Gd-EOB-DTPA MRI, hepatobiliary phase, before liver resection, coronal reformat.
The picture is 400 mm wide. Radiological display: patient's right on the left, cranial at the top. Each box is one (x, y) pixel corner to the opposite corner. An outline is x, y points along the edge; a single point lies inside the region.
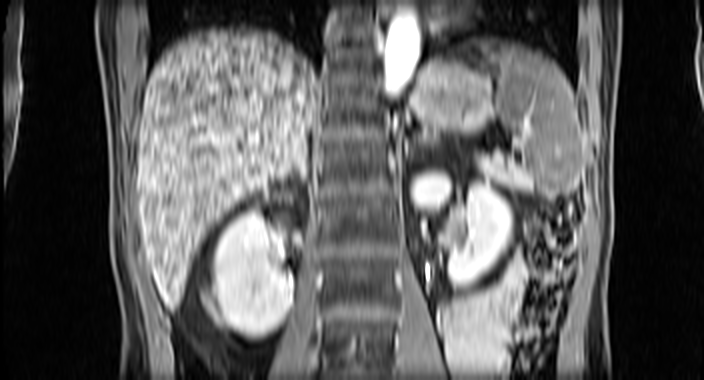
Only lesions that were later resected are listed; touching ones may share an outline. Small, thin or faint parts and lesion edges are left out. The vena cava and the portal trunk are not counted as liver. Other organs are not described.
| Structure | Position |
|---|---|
| liver | (138, 26) to (309, 305) |
| spleen | (502, 53) to (577, 189) |
This slice passes through no resected lesion.